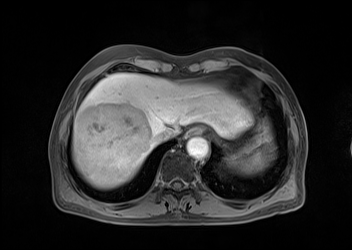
Preoperative liver MRI, hepatobiliary phase (gadoxetate): 6 axial slices through the liver, ordered from head to feet.
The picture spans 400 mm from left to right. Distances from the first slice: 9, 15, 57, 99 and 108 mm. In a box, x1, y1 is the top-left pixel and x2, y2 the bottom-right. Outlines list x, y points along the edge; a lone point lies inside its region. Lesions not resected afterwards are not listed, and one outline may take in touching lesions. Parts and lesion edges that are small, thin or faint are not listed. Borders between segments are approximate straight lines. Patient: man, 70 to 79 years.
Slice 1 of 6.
Cuts Couinaud segments II, IV, VII and VIII. Liver lesion at x1=73 y1=102 x2=152 y2=189, in Couinaud segment VIII, partly also Couinaud segment VII, 104 mm across on this slice.
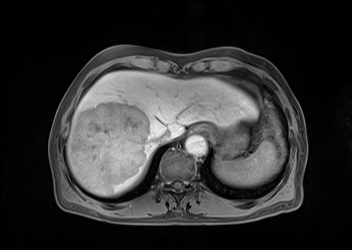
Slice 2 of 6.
Cuts Couinaud segments I, II, IV, VII and VIII. Liver lesion at x1=67 y1=101 x2=149 y2=196, in Couinaud segment VIII with extension into Couinaud segment VII, longest diameter 112 mm here.
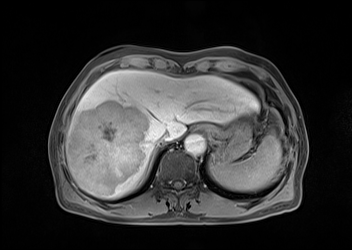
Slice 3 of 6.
Cuts Couinaud segments I, II, IV, VII and VIII. Liver lesion at x1=67 y1=100 x2=147 y2=195, located in Couinaud segments VII and VIII, longest diameter 112 mm here.
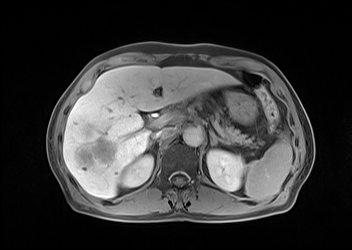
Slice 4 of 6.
Cuts Couinaud segments III, IV, V and VI. Liver lesion at x1=76 y1=126 x2=115 y2=169, located in Couinaud segment V, extending into Couinaud segment VI, measuring 52 mm on this slice.
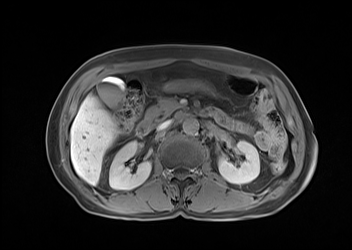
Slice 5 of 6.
Cuts Couinaud segments V and VI.
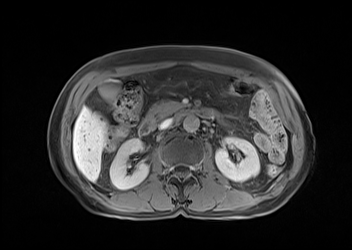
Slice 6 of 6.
Cuts the liver.
Impression: liver lesion in Couinaud segments VII and VIII, up to 113 mm across; later resected. Pathology after resection: hepatocellular carcinoma.